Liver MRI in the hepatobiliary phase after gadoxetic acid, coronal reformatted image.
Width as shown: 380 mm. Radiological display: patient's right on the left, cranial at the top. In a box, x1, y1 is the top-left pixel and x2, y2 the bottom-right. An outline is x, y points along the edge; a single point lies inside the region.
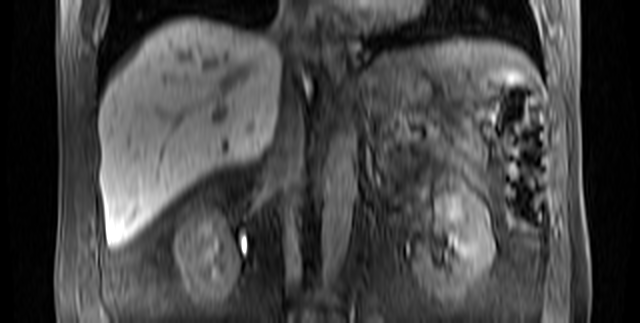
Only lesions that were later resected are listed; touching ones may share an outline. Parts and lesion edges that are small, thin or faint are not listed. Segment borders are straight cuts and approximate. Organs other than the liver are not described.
{"segment 5": "outline 105,101 275,101 277,109 267,145 257,155 249,160 229,160 226,166 214,166 198,176 130,236 122,213 104,201 100,180 100,112", "segment 6": "outline 104,202 108,202 111,207 117,208 123,218 123,225 125,230 129,233 129,236 127,236 124,241 121,241 118,246 108,245 108,233 106,230 106,208", "segment 8": "outline 171,20 214,20 229,30 246,30 249,35 262,35 273,46 279,61 275,100 106,100 110,82 118,71 126,69 149,35"}
No resected lesion lies on this slice.